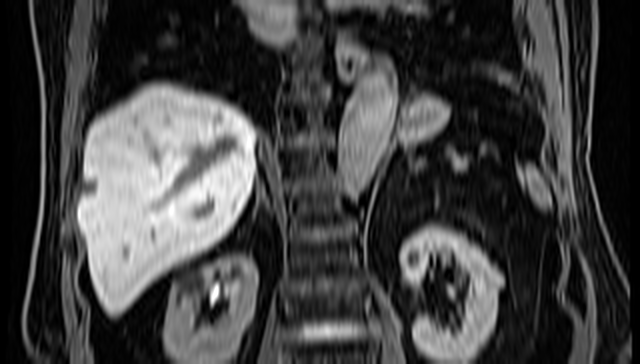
Preoperative liver MRI, hepatobiliary phase (gadoxetate), coronal reconstruction from the axial series.
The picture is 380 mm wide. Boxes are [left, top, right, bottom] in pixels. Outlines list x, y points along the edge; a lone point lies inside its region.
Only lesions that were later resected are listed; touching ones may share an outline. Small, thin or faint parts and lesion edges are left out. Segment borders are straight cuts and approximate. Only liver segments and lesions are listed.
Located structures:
- Segment 6: [78, 166, 257, 317]
- Segment 7: [84, 86, 255, 166]